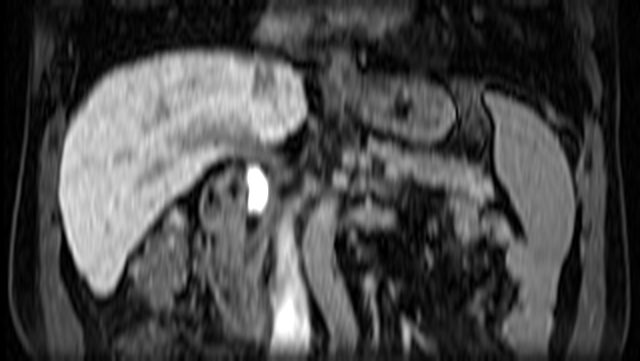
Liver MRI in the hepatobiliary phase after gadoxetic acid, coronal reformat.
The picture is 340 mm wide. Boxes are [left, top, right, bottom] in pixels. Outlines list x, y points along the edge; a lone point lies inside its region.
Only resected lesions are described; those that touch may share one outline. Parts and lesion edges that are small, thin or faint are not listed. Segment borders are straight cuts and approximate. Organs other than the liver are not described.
{"Couinaud segment I": "[246, 62, 305, 140]", "Couinaud segment V": "[60, 141, 221, 292]", "Couinaud segment VIII": "[66, 51, 255, 140]"}
This slice passes through no resected lesion.